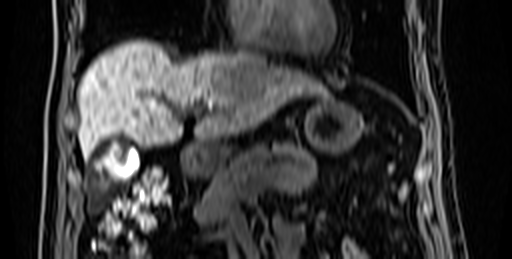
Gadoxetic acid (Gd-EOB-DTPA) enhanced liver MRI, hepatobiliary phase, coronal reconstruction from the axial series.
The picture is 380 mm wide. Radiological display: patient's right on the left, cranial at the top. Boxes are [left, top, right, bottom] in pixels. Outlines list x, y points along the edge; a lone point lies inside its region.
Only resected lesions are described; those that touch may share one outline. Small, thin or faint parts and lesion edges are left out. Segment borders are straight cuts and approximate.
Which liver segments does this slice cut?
Segments II, III, IV and V.
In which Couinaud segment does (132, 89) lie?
Segment IV (left medial section).
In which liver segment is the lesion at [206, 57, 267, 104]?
Segment II.
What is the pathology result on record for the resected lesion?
Hepatocellular carcinoma.